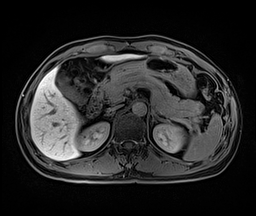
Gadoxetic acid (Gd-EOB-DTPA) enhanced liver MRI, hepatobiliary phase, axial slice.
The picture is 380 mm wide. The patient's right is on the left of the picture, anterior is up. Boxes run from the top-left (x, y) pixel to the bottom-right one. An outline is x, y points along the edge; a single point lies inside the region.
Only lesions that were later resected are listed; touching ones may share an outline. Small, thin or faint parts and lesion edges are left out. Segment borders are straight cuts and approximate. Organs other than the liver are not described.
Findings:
- Segment 3: (102, 54) to (140, 61)
- Segment 5: (30, 71) to (79, 132)
- Segment 6: outline 76,124 79,124 79,125 74,136 74,143 75,148 79,154 75,157 63,160 54,159 43,153 32,138 31,133 33,132